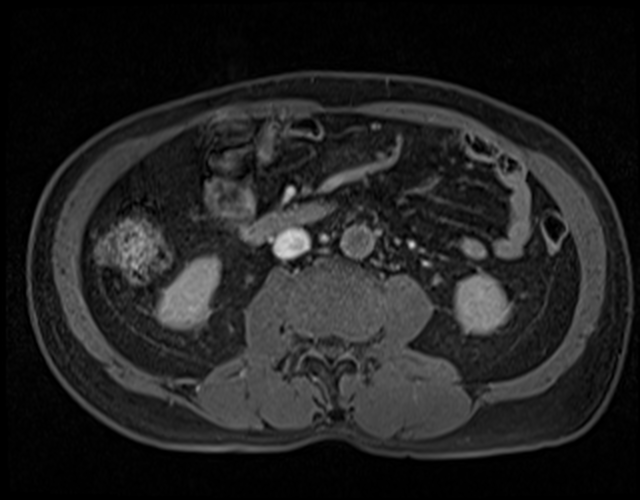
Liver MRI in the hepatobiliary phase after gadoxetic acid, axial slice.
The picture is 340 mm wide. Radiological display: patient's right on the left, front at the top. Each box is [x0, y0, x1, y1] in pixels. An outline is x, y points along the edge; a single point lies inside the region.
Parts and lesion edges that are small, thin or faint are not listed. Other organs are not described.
On this slice:
- Right back muscle group (paraspinal): [198, 368, 321, 429]
- Left back muscle group (paraspinal): [340, 370, 469, 435]